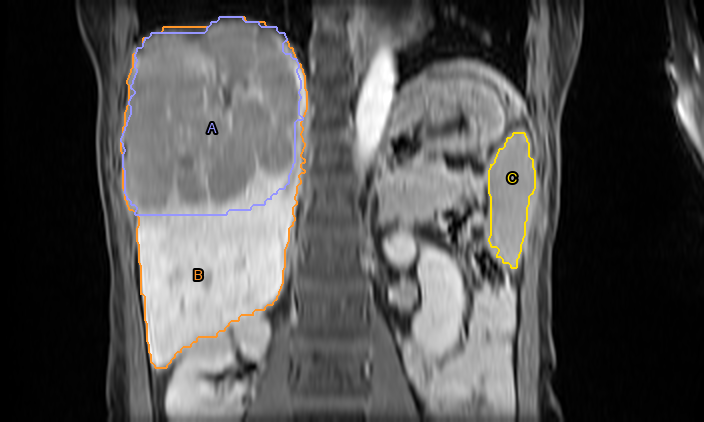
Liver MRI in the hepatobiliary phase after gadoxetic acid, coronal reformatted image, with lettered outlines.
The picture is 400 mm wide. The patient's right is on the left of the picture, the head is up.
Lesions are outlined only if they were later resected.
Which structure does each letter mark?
A: liver lesion (later resected)
B: liver
C: spleen